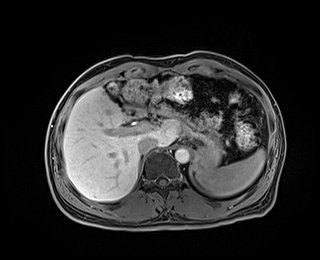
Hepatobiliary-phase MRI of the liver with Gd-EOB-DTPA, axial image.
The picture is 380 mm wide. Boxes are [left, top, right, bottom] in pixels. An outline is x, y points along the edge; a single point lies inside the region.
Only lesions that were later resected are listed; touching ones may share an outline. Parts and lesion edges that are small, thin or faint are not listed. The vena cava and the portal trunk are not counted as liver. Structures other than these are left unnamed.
The liver lies at outline 93,89 104,90 118,105 122,115 121,125 130,134 150,132 164,119 176,119 181,125 181,132 166,146 159,146 157,139 153,137 144,136 138,140 140,156 134,182 117,199 87,198 75,187 65,170 65,128 77,100. The spleen lies at outline 259,150 264,151 264,155 259,166 252,177 234,191 215,192 204,186 197,178 197,173 199,171 221,169 222,167 236,164 237,162 249,159.